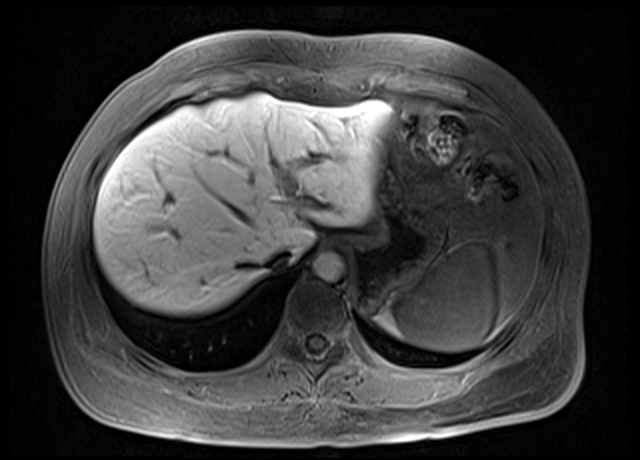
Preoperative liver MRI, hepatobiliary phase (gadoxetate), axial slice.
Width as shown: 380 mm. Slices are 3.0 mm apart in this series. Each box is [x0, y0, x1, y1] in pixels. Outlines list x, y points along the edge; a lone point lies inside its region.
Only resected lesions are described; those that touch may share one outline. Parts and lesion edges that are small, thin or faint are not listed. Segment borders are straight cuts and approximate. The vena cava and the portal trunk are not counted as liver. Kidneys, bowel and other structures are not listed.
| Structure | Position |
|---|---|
| liver | [94, 94, 389, 313] |
| spleen | [396, 244, 495, 349] |
No lesion that was later resected is cut by this slice.